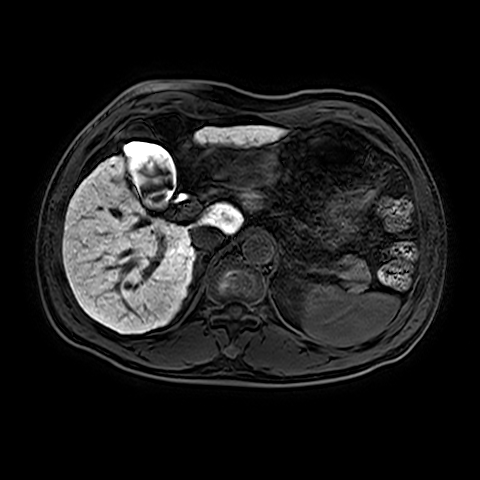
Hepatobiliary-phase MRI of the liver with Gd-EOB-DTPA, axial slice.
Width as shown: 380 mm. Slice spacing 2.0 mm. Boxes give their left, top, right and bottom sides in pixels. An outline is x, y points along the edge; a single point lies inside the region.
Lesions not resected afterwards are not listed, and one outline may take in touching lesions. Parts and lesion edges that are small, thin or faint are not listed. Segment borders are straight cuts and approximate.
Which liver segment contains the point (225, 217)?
Segment I.
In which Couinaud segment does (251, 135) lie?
Segment III.
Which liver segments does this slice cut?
Segments I, III, V and VI.
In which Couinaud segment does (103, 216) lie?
Segment V.